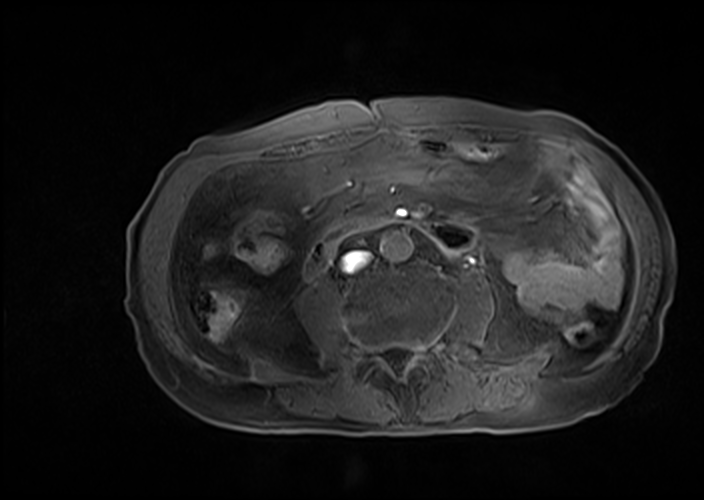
Gadoxetic acid (Gd-EOB-DTPA) enhanced liver MRI, hepatobiliary phase, axial image.
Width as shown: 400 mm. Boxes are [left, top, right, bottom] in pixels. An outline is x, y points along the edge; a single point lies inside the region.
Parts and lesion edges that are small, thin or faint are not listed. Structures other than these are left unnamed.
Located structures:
- Right paraspinal muscle group: outline 340,370 345,372 345,383 350,390 358,384 365,384 385,398 385,419 320,419 309,413 290,411 274,399 276,388 297,388 313,396 316,392 325,390 326,380
- Left paraspinal muscle group: outline 446,362 476,376 491,376 502,380 513,378 517,391 505,405 497,409 466,409 450,415 447,419 418,419 416,414 422,407 418,394 430,384 441,386 446,383 442,371